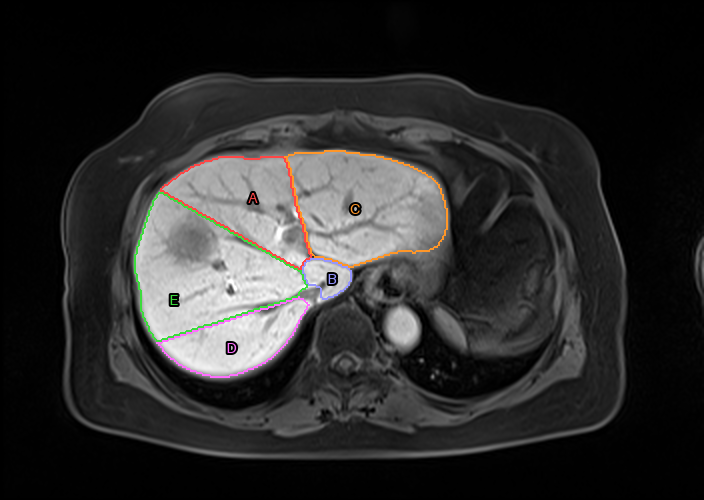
Hepatobiliary-phase MRI of the liver with Gd-EOB-DTPA, axial image, with regions outlined and lettered.
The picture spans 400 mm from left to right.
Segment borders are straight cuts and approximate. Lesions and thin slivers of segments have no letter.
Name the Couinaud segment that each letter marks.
A: S4
B: S1
C: S2
D: S7
E: S8